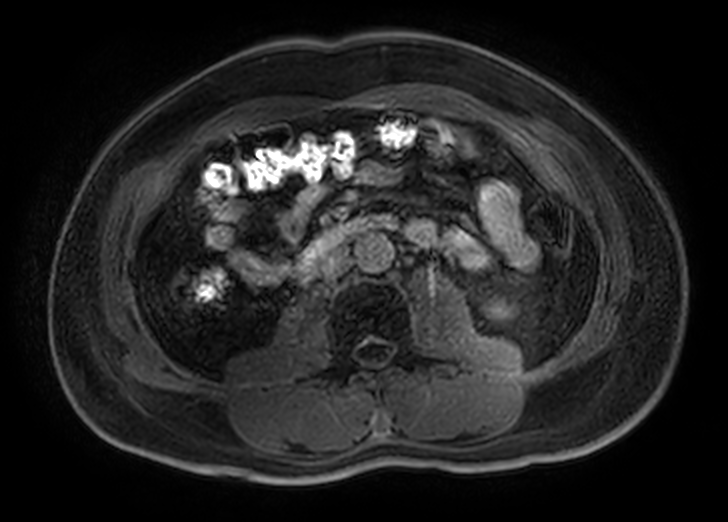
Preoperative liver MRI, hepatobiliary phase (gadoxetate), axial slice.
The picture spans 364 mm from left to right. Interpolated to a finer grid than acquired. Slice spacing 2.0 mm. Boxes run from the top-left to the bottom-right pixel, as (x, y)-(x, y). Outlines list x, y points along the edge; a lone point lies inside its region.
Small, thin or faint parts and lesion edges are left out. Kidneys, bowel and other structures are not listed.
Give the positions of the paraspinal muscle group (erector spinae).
The right paraspinal muscle group (erector spinae) occupies (230, 386)-(373, 453). The left paraspinal muscle group (erector spinae) is seen at (384, 368)-(523, 439).